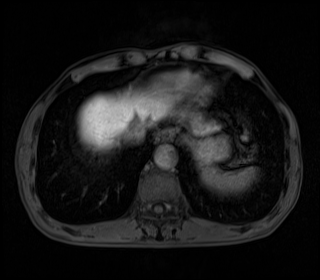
Gd-EOB-DTPA MRI, hepatobiliary phase, before liver resection, axial slice.
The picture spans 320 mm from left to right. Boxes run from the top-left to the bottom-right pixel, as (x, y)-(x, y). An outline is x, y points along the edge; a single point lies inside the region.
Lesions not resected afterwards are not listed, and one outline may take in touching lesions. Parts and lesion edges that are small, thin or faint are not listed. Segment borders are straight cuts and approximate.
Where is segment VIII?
Outline (87, 105) (118, 119) (126, 125) (111, 140) (97, 143) (86, 141) (81, 133) (81, 114).
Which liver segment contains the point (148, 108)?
Segment II.
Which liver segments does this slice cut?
Segments II, IV and VIII.
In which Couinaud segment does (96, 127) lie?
Segment VIII.
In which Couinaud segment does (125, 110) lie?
Segment IV.